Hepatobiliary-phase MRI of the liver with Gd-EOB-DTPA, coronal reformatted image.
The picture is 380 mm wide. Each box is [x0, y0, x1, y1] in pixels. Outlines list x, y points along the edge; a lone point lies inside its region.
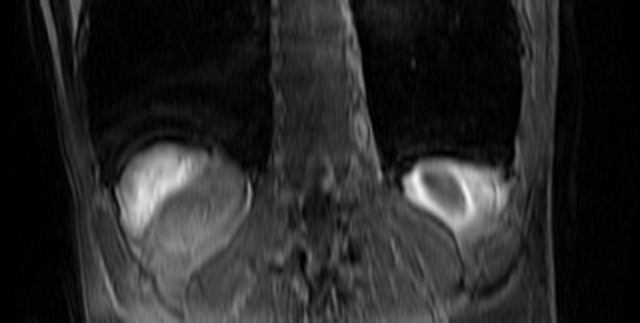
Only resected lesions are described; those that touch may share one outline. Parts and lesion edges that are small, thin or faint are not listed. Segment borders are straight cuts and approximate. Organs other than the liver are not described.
Couinaud segment VI: [132, 166, 187, 221]. Couinaud segment VII: [144, 146, 189, 166].